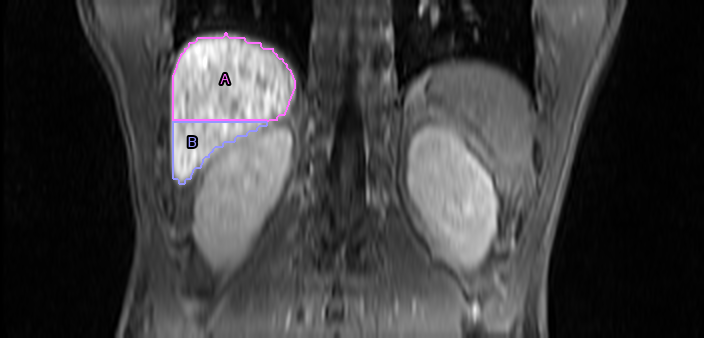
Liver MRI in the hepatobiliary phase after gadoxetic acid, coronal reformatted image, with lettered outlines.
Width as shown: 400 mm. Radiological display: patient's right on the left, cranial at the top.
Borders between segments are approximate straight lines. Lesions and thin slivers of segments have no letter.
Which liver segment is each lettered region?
A: segment VII (right posterior section, superior)
B: segment VI (right posterior section, inferior)